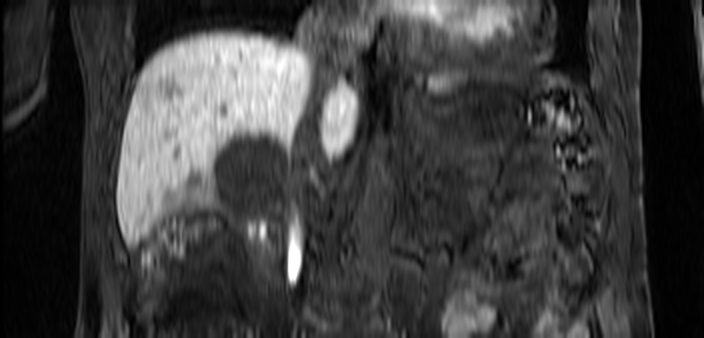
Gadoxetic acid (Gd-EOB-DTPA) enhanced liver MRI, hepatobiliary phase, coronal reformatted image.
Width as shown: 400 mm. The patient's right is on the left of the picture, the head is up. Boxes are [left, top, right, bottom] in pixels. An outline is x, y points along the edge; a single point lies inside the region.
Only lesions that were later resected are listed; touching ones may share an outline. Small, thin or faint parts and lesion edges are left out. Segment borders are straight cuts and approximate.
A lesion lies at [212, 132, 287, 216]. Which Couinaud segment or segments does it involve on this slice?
Segment 5.
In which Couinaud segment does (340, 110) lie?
Segment 1.
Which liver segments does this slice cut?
Segments 1, 2, 5 and 8.
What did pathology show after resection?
Hepatocellular carcinoma.